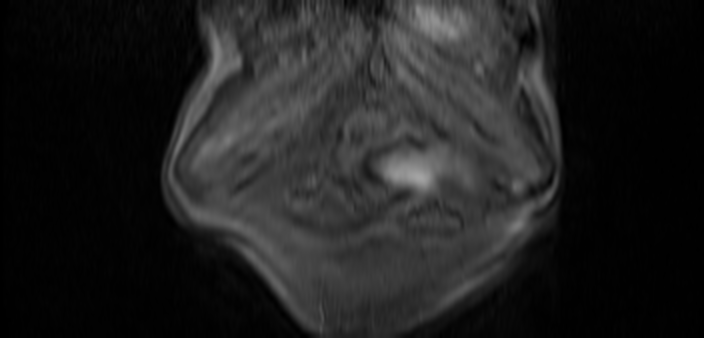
Gadoxetic acid (Gd-EOB-DTPA) enhanced liver MRI, hepatobiliary phase, coronal reformat.
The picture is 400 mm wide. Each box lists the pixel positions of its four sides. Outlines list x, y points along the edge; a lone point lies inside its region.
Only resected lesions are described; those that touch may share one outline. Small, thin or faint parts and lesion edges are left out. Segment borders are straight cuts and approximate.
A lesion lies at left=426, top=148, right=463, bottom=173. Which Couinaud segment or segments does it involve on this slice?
Segments II and III.
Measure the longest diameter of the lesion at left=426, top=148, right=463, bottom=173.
About 21 mm.
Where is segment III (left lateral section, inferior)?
left=372, top=158, right=483, bottom=199.
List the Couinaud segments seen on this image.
Segments II and III.
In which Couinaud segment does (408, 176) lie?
Segment III (left lateral section, inferior).